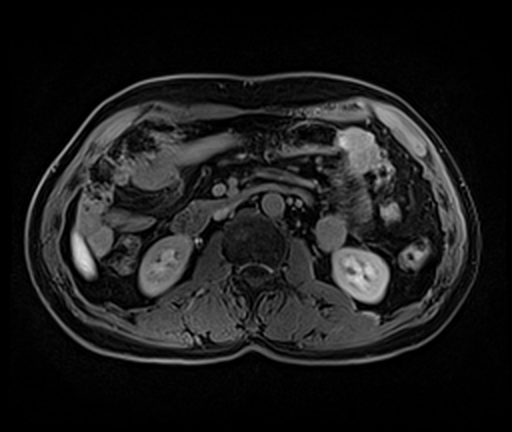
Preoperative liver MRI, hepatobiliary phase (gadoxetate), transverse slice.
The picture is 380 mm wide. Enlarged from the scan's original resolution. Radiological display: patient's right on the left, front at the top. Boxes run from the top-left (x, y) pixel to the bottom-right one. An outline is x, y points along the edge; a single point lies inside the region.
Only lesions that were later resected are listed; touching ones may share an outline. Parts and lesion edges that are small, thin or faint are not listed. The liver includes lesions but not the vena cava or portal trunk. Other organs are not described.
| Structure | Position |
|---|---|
| liver | outline 74,234 77,234 81,238 81,241 83,242 83,245 85,246 85,249 93,262 93,273 91,275 86,275 76,263 76,258 74,257 74,246 72,245 72,238 74,237 |
| right paraspinal muscle group (erector spinae) | outline 214,290 243,300 245,315 235,326 239,333 233,339 210,339 212,334 206,331 198,333 195,341 170,341 154,339 140,331 138,316 142,312 170,306 179,308 182,300 199,300 |
| left paraspinal muscle group (erector spinae) | outline 276,296 284,300 288,296 309,300 318,310 329,308 354,316 367,316 375,325 369,335 335,345 296,345 291,339 270,339 264,331 266,326 258,317 258,304 264,298 |
This slice passes through no resected lesion.